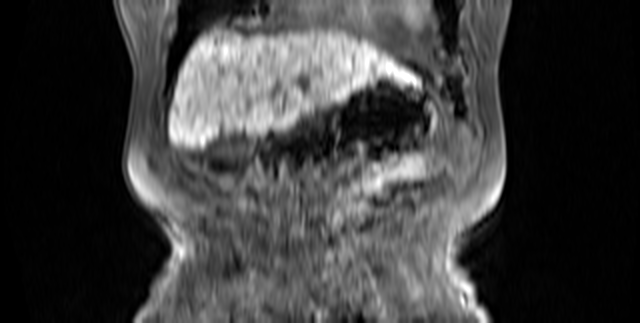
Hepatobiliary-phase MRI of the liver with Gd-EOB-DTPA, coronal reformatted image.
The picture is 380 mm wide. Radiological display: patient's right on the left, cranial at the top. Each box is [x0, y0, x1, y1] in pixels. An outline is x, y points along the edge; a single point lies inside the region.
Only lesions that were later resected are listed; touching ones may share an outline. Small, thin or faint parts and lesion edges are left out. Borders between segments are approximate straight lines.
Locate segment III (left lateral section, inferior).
Outline 285,85 357,89 342,100 327,100 324,105 305,110 282,130 271,125 253,135 250,130 231,130 222,125 223,116 250,109 251,86.
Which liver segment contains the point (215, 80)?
Segment IV (left medial section).
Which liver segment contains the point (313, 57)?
Segment II (left lateral section, superior).
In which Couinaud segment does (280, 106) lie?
Segment III (left lateral section, inferior).
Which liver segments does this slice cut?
Segments II, III and IV.
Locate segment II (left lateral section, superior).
[284, 30, 423, 85].